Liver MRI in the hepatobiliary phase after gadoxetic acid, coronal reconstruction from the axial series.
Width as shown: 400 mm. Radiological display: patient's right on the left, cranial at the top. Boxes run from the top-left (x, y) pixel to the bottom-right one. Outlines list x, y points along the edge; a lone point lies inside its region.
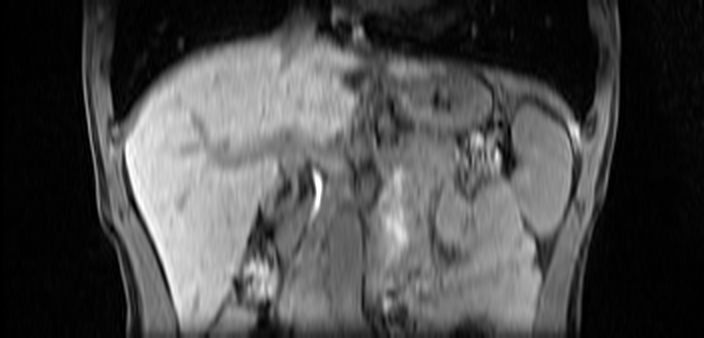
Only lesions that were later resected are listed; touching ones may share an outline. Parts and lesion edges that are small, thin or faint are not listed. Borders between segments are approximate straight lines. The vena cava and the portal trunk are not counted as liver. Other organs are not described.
The liver is seen at outline 271,37 287,58 296,48 361,54 354,68 339,75 343,88 357,96 355,120 340,142 318,152 298,131 289,133 275,154 277,178 259,196 217,315 198,332 183,332 126,167 126,138 136,125 132,117 152,85 187,58. The spleen is seen at outline 521,111 540,111 548,116 561,128 569,149 569,167 550,237 543,237 534,225 518,186 512,183 524,162 514,135.
No resected lesion lies on this slice.